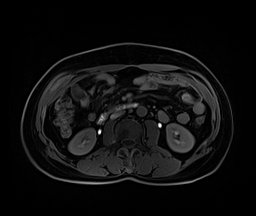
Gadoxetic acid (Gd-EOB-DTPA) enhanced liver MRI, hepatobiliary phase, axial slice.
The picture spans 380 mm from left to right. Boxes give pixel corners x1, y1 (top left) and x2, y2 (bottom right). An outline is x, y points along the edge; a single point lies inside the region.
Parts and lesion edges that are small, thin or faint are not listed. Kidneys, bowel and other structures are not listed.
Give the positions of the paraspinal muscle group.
Right paraspinal muscle group: outline 105,153 108,153 108,157 111,153 122,159 123,165 121,172 113,173 105,164 102,167 108,173 105,176 95,176 84,173 76,167 79,161 92,159. The left paraspinal muscle group is seen at outline 147,154 150,158 152,154 160,154 163,158 177,159 180,165 175,172 161,176 153,175 153,172 158,167 157,165 155,167 152,166 149,173 141,173 137,168 137,158.